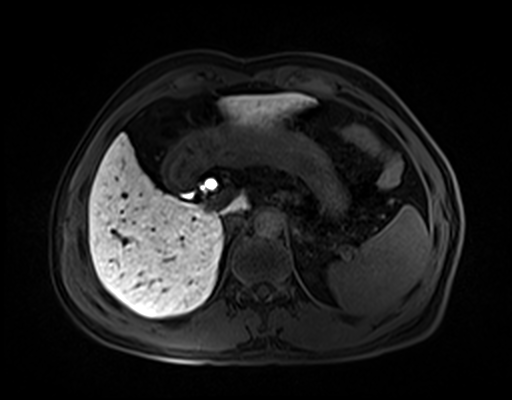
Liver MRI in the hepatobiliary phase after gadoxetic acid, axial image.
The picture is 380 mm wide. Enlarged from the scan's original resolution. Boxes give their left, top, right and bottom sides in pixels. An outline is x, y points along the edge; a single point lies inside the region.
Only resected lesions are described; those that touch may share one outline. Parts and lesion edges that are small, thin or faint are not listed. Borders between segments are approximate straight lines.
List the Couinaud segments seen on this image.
S1, S3, S5 and S6.
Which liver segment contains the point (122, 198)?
S5.
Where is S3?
left=220, top=92, right=313, bottom=127.
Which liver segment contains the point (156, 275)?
S6.